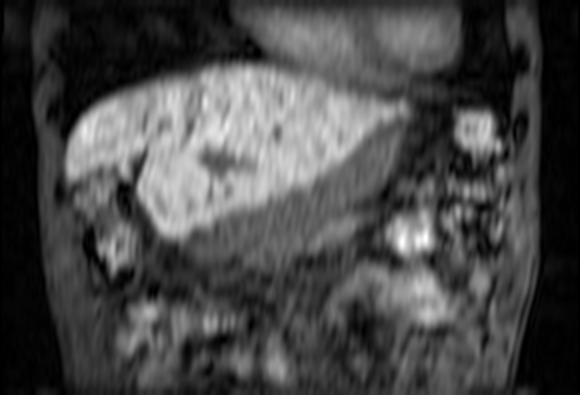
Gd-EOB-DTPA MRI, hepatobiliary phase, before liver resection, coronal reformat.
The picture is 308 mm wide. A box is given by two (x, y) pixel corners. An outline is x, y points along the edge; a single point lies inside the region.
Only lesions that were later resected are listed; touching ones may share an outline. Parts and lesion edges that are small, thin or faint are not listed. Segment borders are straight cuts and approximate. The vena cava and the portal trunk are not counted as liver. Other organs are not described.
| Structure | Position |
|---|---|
| liver | (66, 66)-(403, 236) |
No resected lesion lies on this slice.